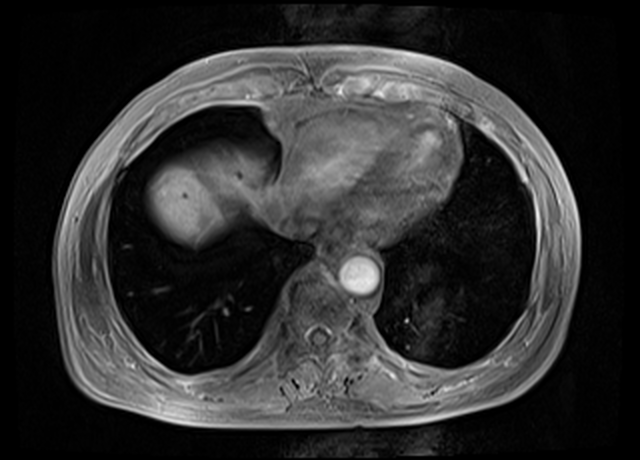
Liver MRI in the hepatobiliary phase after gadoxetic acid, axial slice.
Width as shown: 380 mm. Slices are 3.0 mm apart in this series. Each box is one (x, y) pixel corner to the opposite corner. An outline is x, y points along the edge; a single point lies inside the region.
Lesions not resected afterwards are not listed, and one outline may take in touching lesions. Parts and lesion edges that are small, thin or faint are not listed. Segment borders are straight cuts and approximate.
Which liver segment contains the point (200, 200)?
Segment VIII.
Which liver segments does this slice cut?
Segments IV and VIII.